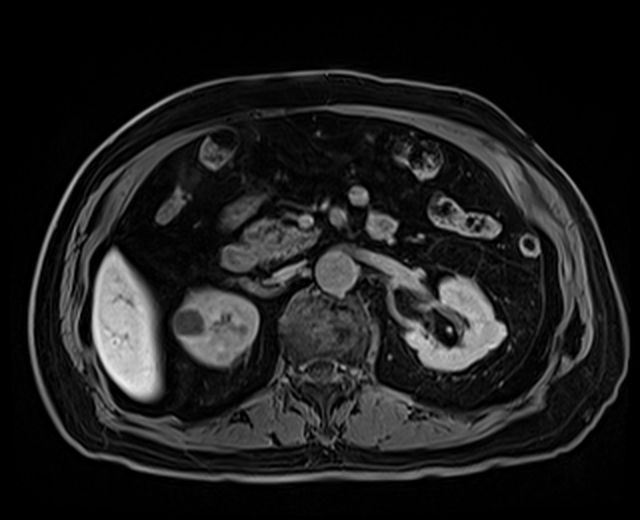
Preoperative liver MRI, hepatobiliary phase (gadoxetate), axial slice.
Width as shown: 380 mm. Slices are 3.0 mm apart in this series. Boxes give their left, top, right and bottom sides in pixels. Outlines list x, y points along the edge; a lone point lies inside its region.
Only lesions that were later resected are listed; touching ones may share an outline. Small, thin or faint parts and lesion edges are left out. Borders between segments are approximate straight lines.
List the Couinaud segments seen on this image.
S5 and S6.
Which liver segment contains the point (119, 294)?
S5.